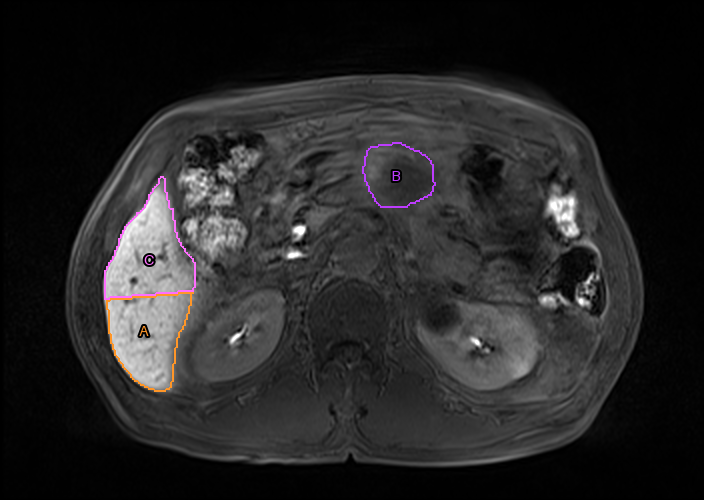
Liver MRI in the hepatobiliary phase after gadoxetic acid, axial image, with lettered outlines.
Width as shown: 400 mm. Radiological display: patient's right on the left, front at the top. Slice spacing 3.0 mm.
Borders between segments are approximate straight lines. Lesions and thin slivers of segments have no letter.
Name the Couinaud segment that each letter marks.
A: segment 6
B: segment 3
C: segment 5